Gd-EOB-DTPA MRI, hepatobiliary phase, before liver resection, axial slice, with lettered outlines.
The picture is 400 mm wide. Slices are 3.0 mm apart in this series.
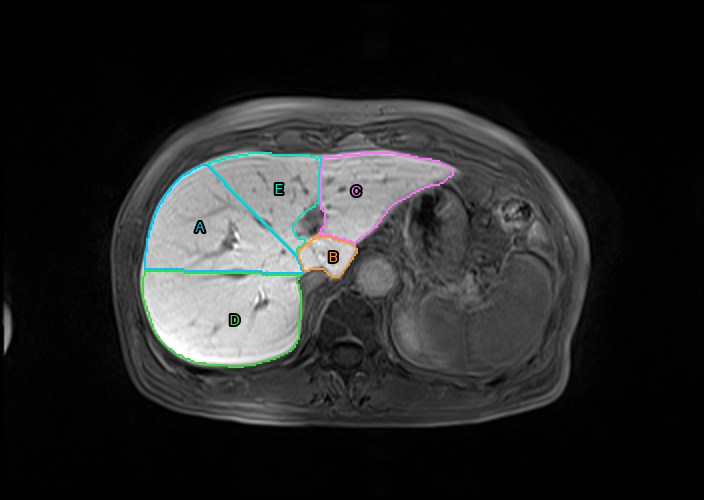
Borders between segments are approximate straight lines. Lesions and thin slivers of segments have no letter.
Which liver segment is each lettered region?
A: segment VIII (right anterior section, superior)
B: segment I (caudate lobe)
C: segment II (left lateral section, superior)
D: segment VII (right posterior section, superior)
E: segment IV (left medial section)